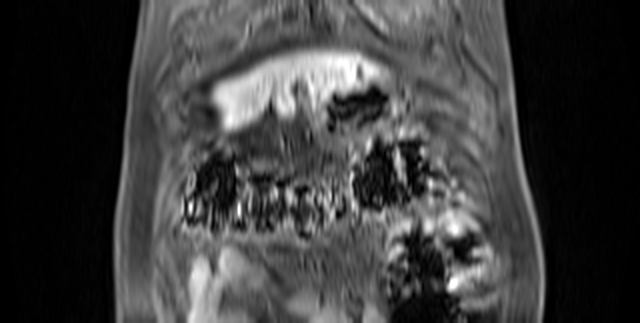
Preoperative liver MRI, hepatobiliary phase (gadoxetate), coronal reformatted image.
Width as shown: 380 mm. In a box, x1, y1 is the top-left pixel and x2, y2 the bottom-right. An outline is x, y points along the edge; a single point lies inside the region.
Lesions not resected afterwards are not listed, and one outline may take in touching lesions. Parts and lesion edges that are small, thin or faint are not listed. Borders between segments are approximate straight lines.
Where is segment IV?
Outline 262,61 269,61 269,79 275,81 267,104 261,114 246,125 225,125 214,99 218,82 228,81 231,76 244,76 246,71 260,66.
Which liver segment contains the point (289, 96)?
Segment III.
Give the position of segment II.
Outline 297,50 356,50 365,61 377,61 379,66 385,66 385,74 377,75 374,80 271,80 270,61 274,61 276,56 294,56.
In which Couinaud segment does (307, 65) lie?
Segment II.
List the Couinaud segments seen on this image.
Segments II, III and IV.
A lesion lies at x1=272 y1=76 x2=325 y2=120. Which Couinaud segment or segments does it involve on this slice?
Segment III.
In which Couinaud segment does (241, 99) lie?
Segment IV.
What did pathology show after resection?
Hepatocellular carcinoma.